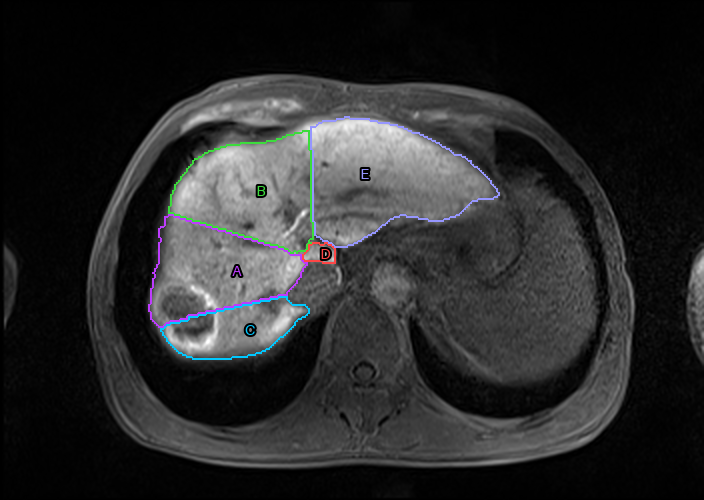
Hepatobiliary-phase MRI of the liver with Gd-EOB-DTPA, transverse slice, with regions outlined and lettered.
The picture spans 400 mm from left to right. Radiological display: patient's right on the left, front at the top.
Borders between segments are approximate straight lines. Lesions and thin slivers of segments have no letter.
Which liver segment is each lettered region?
A: segment VIII
B: segment IV
C: segment VII
D: segment I
E: segment II